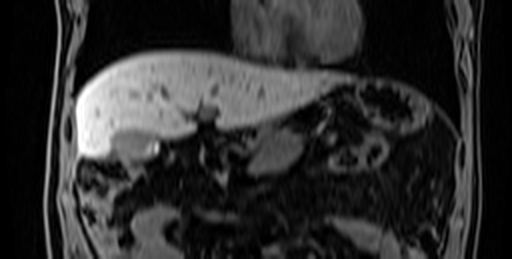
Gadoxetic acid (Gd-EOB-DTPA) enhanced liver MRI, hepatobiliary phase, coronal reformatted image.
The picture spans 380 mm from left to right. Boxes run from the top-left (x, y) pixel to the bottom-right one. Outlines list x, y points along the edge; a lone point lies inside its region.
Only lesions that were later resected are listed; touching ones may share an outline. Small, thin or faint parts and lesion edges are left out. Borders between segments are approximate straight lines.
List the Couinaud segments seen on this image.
Segments 2, 3, 4, 5 and 8.
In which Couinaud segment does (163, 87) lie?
Segment 4.
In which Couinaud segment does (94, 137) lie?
Segment 5.
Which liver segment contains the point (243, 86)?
Segment 2.